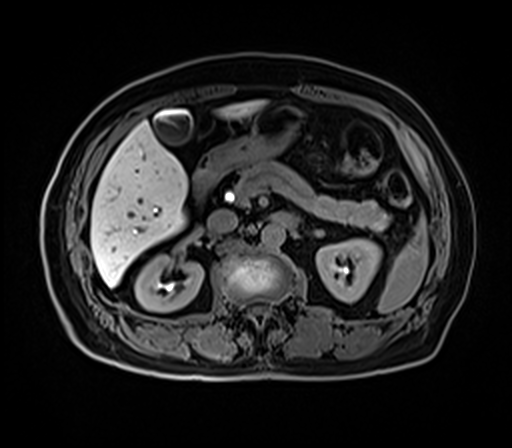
Preoperative liver MRI, hepatobiliary phase (gadoxetate), axial image.
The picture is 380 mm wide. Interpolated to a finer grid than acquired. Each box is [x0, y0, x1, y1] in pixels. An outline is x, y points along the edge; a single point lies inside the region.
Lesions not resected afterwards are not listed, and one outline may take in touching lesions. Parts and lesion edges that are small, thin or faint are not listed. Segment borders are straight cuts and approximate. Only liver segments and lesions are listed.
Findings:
- S3: [218, 100, 265, 117]
- S5: [94, 122, 187, 213]
- S6: [90, 210, 183, 285]